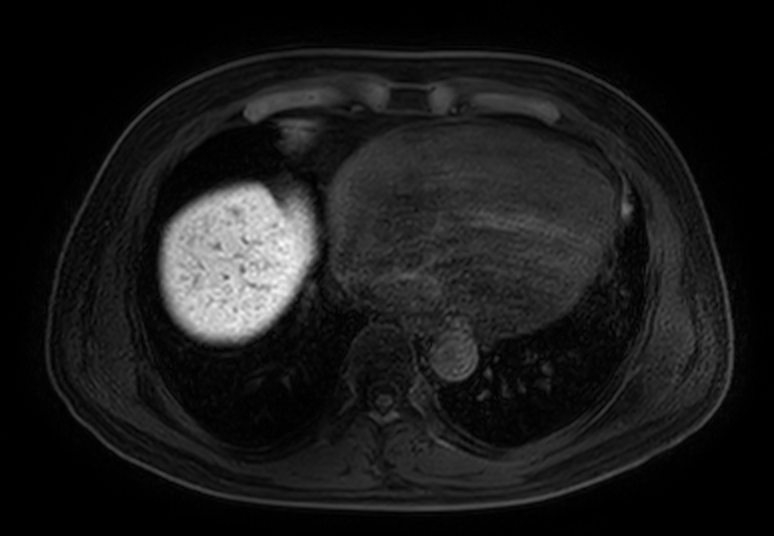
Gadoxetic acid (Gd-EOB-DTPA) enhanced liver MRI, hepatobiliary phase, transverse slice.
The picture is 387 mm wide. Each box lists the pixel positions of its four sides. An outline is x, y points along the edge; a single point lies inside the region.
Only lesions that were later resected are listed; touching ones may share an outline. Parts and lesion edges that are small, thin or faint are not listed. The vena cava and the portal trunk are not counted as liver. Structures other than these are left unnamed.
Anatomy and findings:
- Liver: left=162, top=180, right=317, bottom=341
No resected lesion lies on this slice.